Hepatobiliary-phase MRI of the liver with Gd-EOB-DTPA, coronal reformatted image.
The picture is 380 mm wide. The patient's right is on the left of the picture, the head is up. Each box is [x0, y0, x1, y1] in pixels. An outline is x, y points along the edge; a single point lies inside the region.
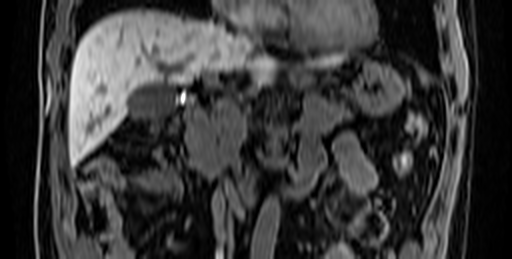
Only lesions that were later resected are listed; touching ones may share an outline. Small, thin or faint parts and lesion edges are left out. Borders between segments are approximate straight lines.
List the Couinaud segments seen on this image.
Segments 2, 4, 5 and 8.
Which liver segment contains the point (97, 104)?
Segment 5.
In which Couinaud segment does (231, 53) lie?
Segment 2.
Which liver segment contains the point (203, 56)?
Segment 4.